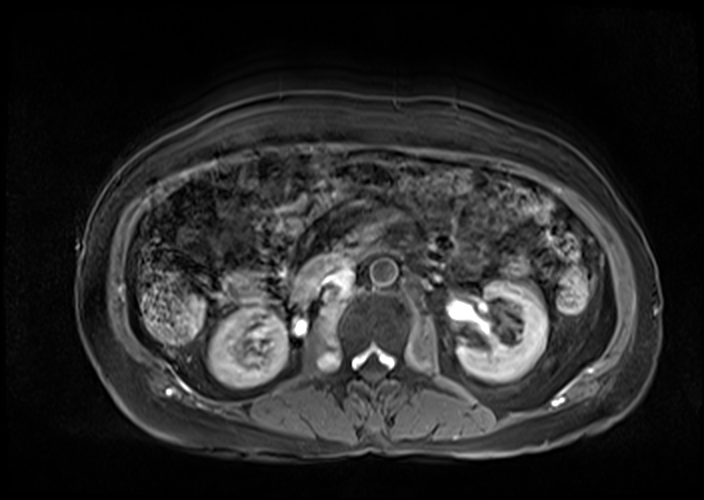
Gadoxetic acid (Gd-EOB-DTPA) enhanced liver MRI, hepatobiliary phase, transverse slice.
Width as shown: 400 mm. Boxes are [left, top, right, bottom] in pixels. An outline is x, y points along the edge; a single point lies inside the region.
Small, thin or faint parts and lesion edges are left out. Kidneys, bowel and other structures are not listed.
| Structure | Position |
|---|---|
| right paraspinal muscle group | [254, 388, 367, 441] |
| left paraspinal muscle group | [386, 390, 493, 437] |